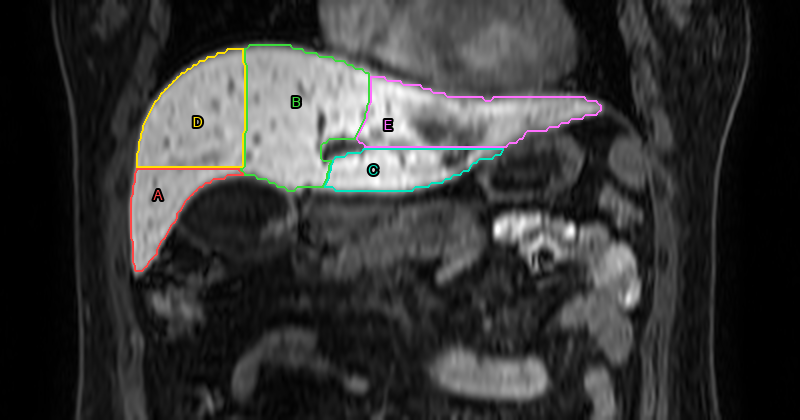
Preoperative liver MRI, hepatobiliary phase (gadoxetate), coronal reconstruction from the axial series, with regions outlined and lettered.
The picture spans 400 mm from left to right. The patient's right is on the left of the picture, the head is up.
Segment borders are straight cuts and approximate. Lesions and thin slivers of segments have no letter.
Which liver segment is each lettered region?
A: segment 5
B: segment 4
C: segment 3
D: segment 8
E: segment 2